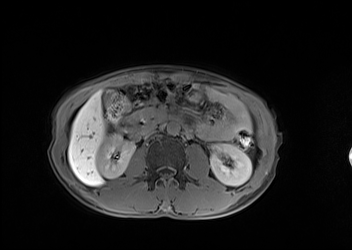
Gd-EOB-DTPA MRI, hepatobiliary phase, before liver resection, transverse slice.
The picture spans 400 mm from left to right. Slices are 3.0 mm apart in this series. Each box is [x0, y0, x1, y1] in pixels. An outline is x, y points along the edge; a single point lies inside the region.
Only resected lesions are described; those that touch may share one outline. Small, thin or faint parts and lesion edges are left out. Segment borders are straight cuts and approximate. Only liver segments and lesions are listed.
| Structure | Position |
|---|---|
| Couinaud segment V | outline 97,92 100,93 100,109 103,124 103,133 99,145 69,147 72,138 73,125 80,110 |
| Couinaud segment VI | outline 90,146 98,146 94,156 94,164 96,171 103,181 95,185 88,184 81,180 73,170 69,159 69,148 |
No resected lesion lies on this slice.